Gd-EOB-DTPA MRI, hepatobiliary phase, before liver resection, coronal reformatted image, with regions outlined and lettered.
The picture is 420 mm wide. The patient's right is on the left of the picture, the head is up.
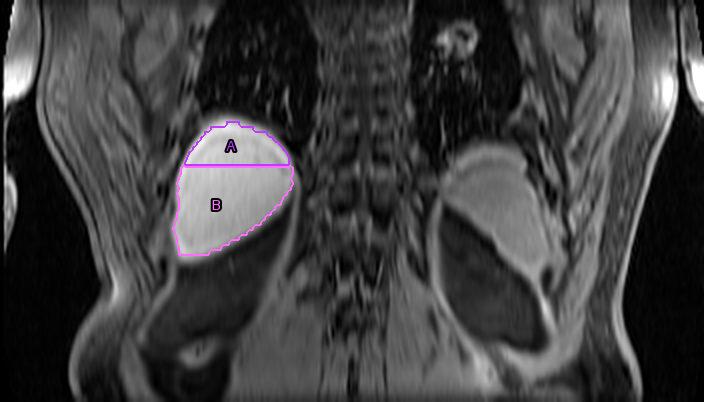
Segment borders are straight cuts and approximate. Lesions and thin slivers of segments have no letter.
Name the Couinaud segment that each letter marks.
A: segment 7
B: segment 6